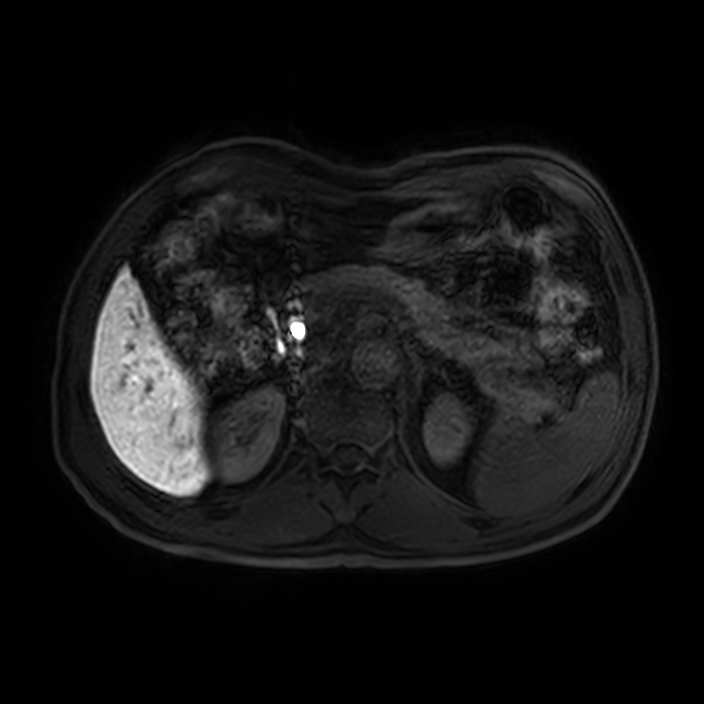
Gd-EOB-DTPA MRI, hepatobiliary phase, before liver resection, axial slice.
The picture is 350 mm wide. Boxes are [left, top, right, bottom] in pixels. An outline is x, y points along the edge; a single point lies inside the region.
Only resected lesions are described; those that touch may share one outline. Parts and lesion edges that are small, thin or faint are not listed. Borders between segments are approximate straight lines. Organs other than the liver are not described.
Segment V lies at outline 124,260 151,310 161,345 187,368 195,381 94,401 92,358 96,338 108,292. Segment VI: outline 190,382 197,398 197,439 205,479 193,493 172,493 148,483 118,457 104,433 94,402.
No resected lesion lies on this slice.